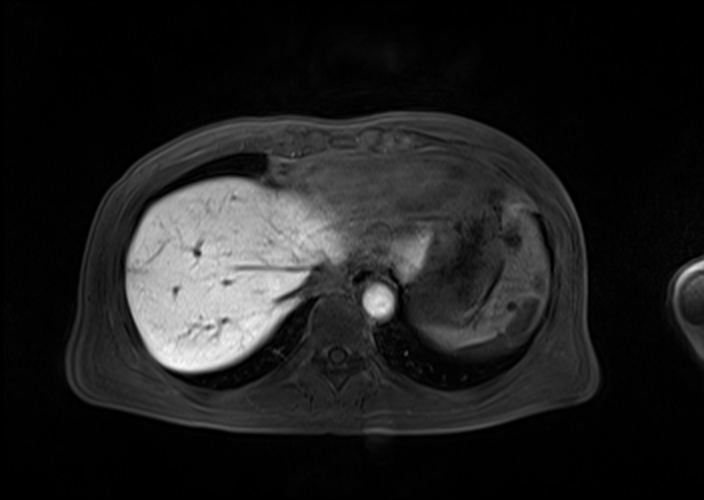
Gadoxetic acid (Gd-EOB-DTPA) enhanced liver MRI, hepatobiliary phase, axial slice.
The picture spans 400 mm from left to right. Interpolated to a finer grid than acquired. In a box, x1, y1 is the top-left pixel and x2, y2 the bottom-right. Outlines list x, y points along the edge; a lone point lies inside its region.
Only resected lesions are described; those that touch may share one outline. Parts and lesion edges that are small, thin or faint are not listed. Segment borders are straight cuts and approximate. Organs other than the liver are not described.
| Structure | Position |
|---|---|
| Couinaud segment II | outline 322,230 335,230 341,236 345,248 343,263 330,263 330,258 322,251 and outline 420,234 427,234 427,247 423,252 421,265 417,273 409,279 398,279 396,258 400,257 400,246 404,240 411,240 |
| Couinaud segment IV | outline 220,178 245,180 268,194 291,196 311,210 321,220 319,261 304,269 239,233 164,199 192,184 |
| Couinaud segment VII | outline 288,294 299,294 297,305 277,322 271,335 257,349 229,367 207,373 178,373 158,363 144,345 |
| Couinaud segment VIII | outline 160,198 207,218 303,268 307,272 305,281 299,289 279,297 144,343 128,311 124,262 142,214 |
This slice passes through no resected lesion.